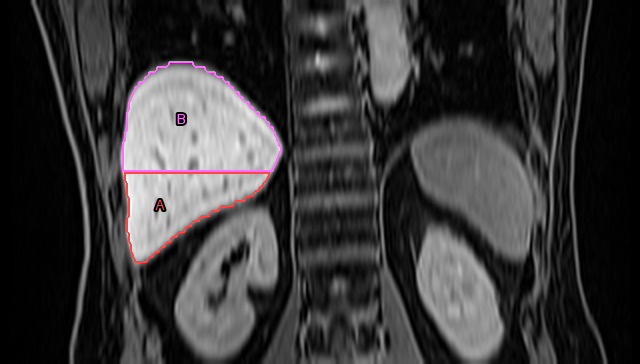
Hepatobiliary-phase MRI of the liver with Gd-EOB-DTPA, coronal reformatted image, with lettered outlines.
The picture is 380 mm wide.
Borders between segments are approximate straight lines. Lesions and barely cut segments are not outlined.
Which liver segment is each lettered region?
A: Couinaud segment VI
B: Couinaud segment VII